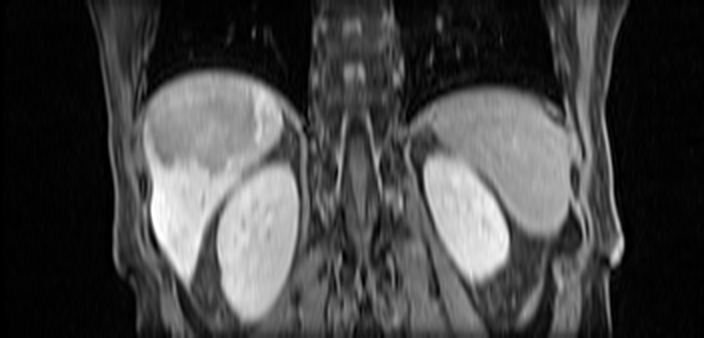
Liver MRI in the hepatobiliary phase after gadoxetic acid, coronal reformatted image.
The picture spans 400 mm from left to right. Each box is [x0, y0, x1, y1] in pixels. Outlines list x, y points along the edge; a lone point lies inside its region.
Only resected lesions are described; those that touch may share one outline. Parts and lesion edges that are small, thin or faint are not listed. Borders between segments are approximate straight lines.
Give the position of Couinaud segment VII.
Outline 195,69 230,69 233,74 246,74 249,79 256,79 259,85 269,85 281,112 281,125 270,147 260,153 148,152 144,112 150,109 150,101 164,88 167,79 182,79.
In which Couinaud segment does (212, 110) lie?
Couinaud segment VII.
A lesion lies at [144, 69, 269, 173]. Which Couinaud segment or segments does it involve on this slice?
Couinaud segment VII, extending into Couinaud segment VI.
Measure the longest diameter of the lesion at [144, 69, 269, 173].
About 77 mm.
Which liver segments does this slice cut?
Couinaud segments VI and VII.
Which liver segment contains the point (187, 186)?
Couinaud segment VI.
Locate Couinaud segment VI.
Outline 148,153 259,154 257,162 243,170 213,207 201,233 190,284 180,278 152,225 150,207 154,180.